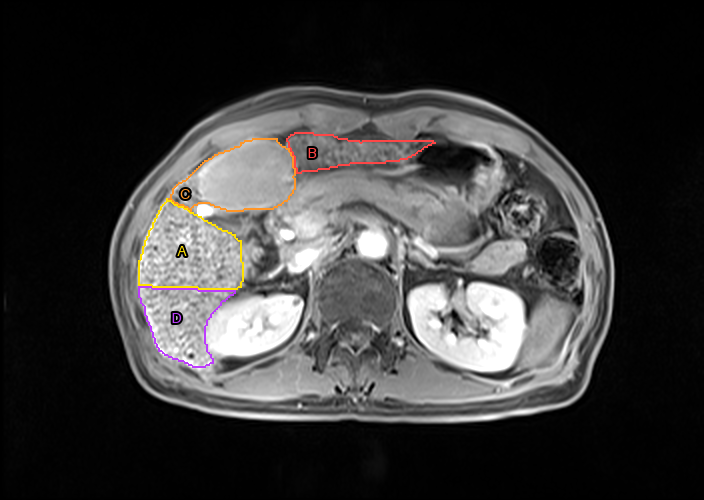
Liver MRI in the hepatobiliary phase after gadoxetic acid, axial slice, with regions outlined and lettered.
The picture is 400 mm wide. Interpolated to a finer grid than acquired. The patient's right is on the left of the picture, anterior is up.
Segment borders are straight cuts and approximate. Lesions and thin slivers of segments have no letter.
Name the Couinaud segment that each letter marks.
A: segment V
B: segment III
C: segment IV
D: segment VI